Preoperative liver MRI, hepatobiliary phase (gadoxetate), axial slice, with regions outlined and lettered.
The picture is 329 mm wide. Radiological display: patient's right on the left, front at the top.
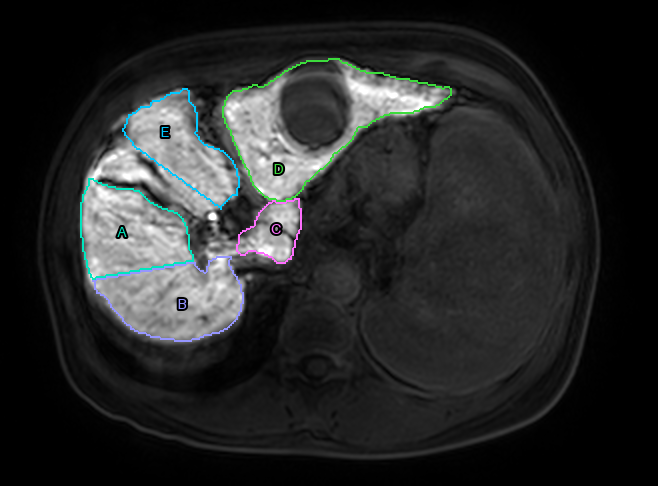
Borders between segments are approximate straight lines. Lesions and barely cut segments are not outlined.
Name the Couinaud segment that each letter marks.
A: segment 5
B: segment 6
C: segment 1
D: segment 3
E: segment 4